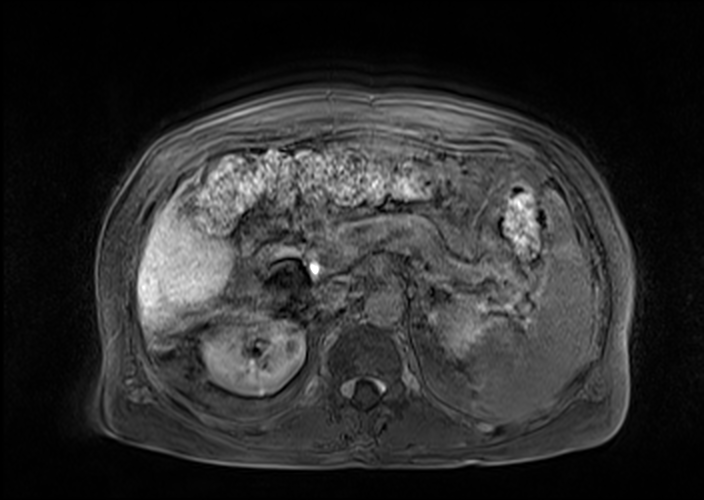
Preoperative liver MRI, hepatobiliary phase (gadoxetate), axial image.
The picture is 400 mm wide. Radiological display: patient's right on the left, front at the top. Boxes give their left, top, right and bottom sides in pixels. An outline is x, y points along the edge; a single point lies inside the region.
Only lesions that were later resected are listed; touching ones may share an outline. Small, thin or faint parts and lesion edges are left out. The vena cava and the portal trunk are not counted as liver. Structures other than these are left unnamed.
The liver occupies outline (166, 206) (173, 206) (200, 234) (225, 242) (233, 250) (233, 265) (227, 287) (213, 301) (188, 307) (159, 331) (148, 333) (140, 313) (138, 280) (150, 234). The spleen occupies outline (562, 238) (577, 248) (587, 307) (591, 308) (583, 355) (571, 377) (535, 403) (517, 411) (500, 411) (490, 401) (490, 388) (518, 361) (522, 346) (536, 333) (546, 284) (550, 283) (554, 246). The right paraspinal musculature lies at (302, 431). The left paraspinal musculature is seen at (424, 426).